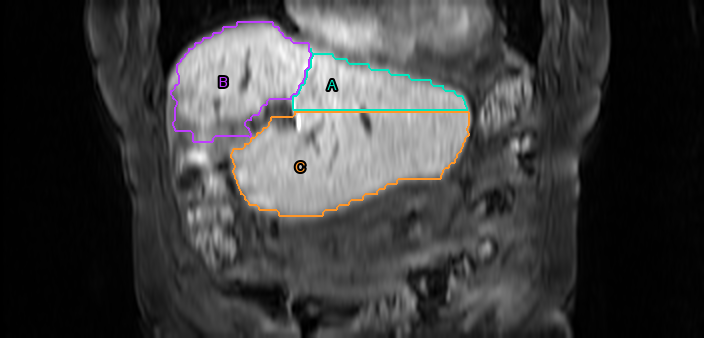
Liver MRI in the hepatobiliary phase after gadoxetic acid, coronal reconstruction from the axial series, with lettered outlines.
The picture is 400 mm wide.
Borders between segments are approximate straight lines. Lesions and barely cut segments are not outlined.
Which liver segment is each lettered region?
A: Couinaud segment II
B: Couinaud segment IV
C: Couinaud segment III